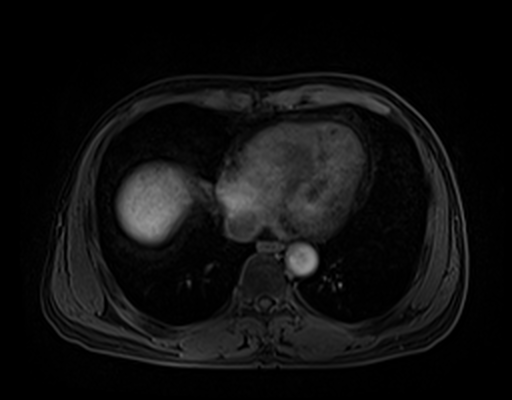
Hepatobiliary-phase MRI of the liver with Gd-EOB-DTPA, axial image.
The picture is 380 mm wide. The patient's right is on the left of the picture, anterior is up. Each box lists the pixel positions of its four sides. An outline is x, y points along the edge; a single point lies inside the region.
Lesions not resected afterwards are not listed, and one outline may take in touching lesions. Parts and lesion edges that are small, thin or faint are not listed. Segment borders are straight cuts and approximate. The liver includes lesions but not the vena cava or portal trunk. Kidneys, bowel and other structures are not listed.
Liver: outline (154, 164) (165, 164) (181, 170) (187, 176) (191, 199) (185, 204) (177, 223) (163, 237) (138, 239) (124, 227) (120, 219) (118, 198) (124, 184) (130, 178) (144, 166).